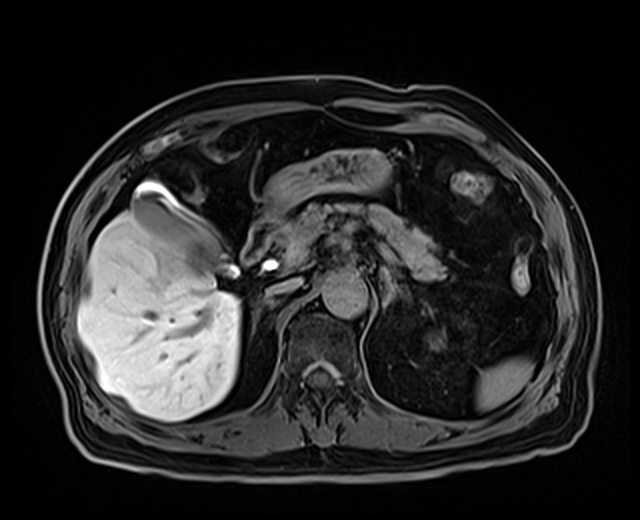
Gadoxetic acid (Gd-EOB-DTPA) enhanced liver MRI, hepatobiliary phase, axial slice.
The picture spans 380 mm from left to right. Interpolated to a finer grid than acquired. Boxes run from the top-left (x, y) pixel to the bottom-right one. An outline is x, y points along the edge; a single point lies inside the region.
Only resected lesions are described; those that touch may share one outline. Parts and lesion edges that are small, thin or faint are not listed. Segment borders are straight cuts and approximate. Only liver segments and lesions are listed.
Couinaud segment V: (131, 274). Couinaud segment VI lies at (170, 369). The focal liver lesion lies at (156, 242) to (219, 287), located in Couinaud segment V, longest diameter 40 mm here, hypointense to the surrounding liver.